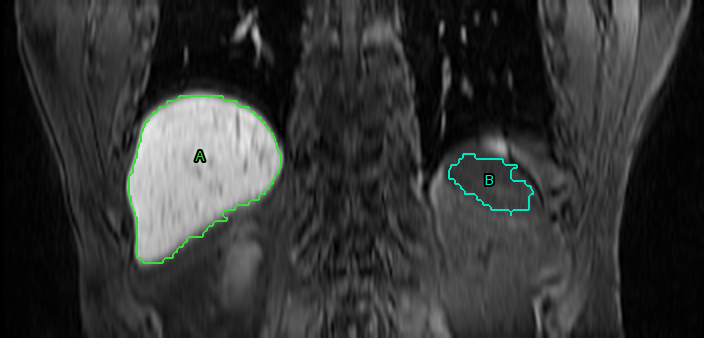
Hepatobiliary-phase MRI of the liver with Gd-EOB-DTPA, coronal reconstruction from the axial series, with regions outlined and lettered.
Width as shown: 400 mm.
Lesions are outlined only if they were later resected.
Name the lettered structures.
A: liver
B: spleen